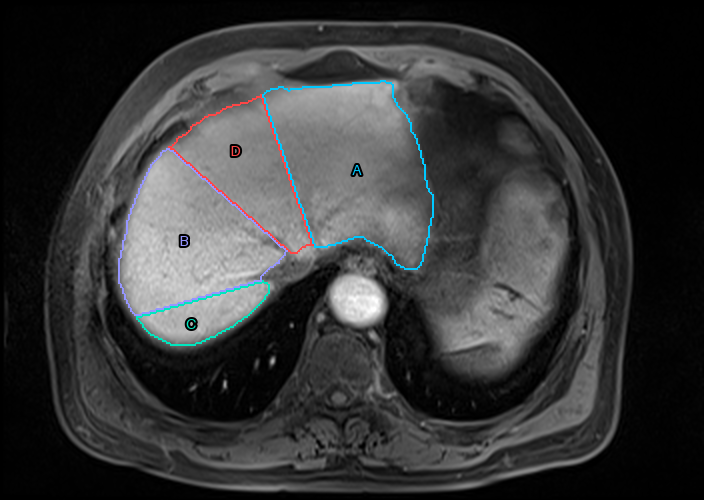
Gd-EOB-DTPA MRI, hepatobiliary phase, before liver resection, transverse slice, with lettered outlines.
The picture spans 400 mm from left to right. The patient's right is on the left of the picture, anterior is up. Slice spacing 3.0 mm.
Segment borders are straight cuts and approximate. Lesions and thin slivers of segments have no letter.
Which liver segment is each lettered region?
A: segment 2
B: segment 8
C: segment 7
D: segment 4